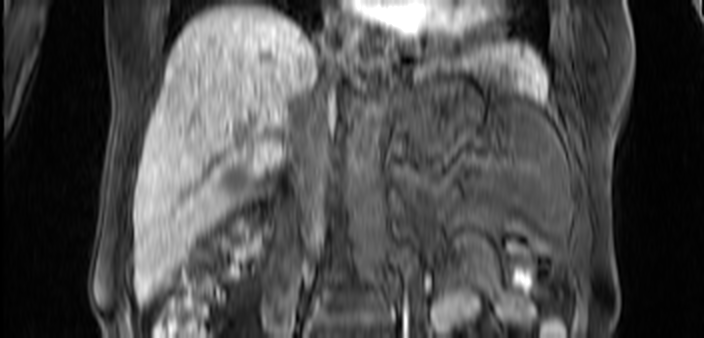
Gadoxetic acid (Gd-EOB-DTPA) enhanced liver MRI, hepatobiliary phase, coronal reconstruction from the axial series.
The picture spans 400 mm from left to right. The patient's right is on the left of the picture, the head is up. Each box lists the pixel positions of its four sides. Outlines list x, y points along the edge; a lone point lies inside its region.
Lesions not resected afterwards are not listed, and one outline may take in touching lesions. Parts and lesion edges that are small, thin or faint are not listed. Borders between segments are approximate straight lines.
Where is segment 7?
Outline (253, 5) (266, 5) (275, 16) (284, 16) (309, 43) (317, 83) (303, 96) (296, 110) (287, 112) (287, 126) (270, 125) (268, 91) (262, 83) (262, 75) (268, 72) (268, 59) (264, 56) (266, 33) (256, 19).
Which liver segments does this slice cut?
Segments 2, 5, 6, 7 and 8.
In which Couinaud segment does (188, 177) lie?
Segment 5.
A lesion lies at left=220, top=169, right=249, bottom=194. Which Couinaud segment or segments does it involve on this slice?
Segment 5.
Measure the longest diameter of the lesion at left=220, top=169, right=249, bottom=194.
About 21 mm.